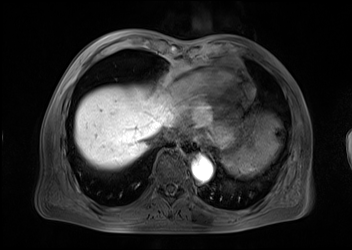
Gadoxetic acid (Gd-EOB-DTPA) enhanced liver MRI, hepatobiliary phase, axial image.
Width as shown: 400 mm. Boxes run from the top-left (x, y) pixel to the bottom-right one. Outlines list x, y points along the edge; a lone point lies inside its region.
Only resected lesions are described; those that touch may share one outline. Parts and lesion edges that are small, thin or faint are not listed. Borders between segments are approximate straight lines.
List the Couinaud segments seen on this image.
S2, S4, S7 and S8.
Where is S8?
Outline 96,88 152,132 152,135 144,139 145,144 78,144 75,142 74,122 78,103 88,92.
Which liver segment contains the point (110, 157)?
S7.
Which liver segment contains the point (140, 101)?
S4.
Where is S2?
(164, 107) to (174, 126).